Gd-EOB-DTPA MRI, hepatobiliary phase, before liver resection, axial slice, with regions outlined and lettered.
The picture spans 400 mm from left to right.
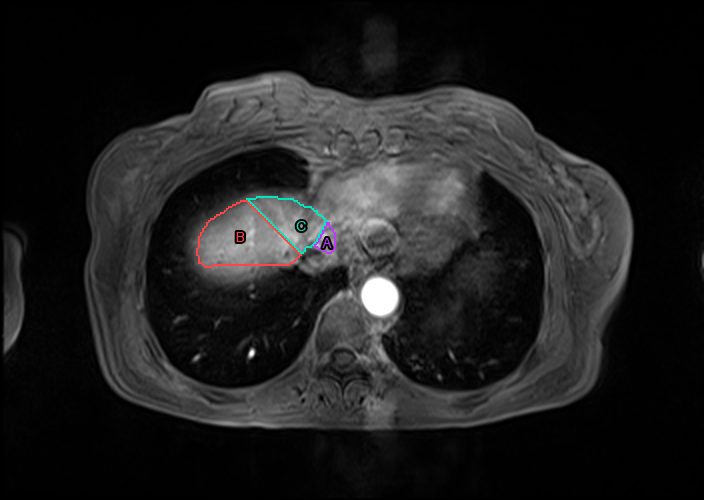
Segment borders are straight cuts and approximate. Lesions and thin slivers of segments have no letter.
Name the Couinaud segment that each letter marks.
A: S2
B: S8
C: S4